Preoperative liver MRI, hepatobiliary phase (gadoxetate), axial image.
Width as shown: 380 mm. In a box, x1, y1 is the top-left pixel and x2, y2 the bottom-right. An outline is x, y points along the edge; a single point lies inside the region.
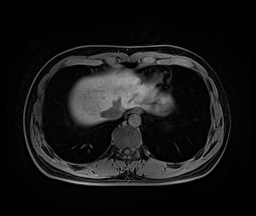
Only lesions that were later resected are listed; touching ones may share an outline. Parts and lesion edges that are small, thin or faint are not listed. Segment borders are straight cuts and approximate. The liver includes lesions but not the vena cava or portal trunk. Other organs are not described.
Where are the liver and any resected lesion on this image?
The liver is seen at x1=70 y1=72 x2=168 y2=124.